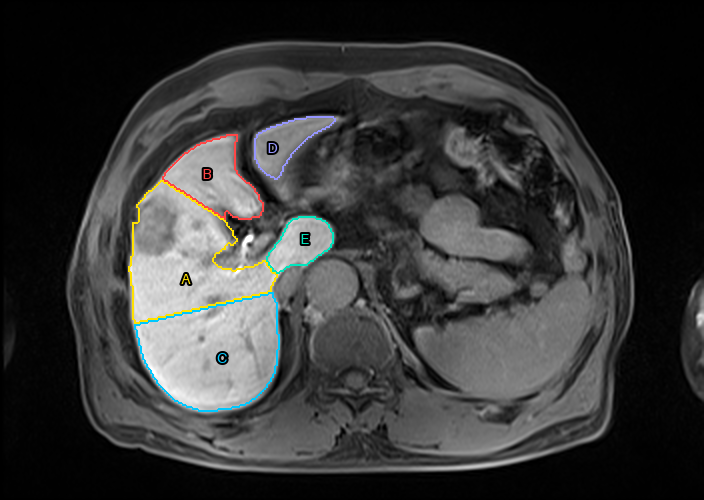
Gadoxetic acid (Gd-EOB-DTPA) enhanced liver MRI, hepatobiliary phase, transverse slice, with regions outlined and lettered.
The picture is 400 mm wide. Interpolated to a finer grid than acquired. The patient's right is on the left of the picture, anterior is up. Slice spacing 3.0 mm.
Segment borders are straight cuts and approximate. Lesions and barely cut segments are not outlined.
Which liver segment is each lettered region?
A: segment V
B: segment IV
C: segment VI
D: segment III
E: segment I